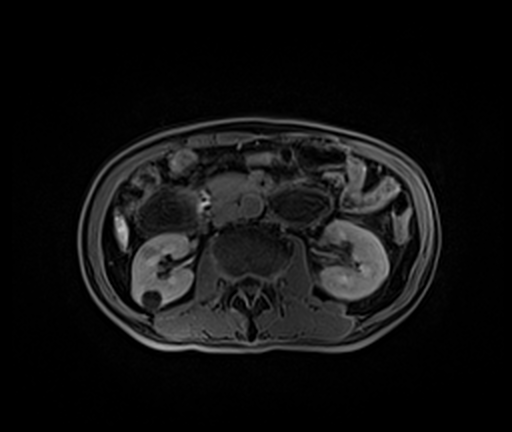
Hepatobiliary-phase MRI of the liver with Gd-EOB-DTPA, axial image.
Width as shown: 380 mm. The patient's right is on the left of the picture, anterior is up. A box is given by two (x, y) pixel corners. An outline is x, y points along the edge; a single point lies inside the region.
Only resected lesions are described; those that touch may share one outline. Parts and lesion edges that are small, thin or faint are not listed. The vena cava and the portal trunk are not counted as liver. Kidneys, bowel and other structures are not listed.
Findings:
- Liver: outline (116, 212) (119, 212) (123, 216) (123, 219) (125, 220) (125, 227) (127, 228) (127, 239) (125, 240) (125, 245) (123, 247) (118, 239) (118, 236) (116, 235) (116, 226) (114, 225) (114, 214)
- Right back muscle group (paraspinal): outline (210, 302) (218, 306) (231, 306) (241, 312) (247, 320) (245, 337) (206, 337) (203, 341) (176, 341) (164, 337) (156, 329) (156, 318) (160, 314) (185, 316) (190, 310) (205, 308)
- Left back muscle group (paraspinal): outline (288, 294) (295, 294) (310, 308) (335, 310) (336, 312) (345, 312) (346, 316) (353, 316) (353, 327) (343, 337) (266, 337) (260, 335) (260, 332) (256, 329) (254, 316) (262, 310) (269, 310) (270, 306) (279, 304) (280, 300)
No lesion that was later resected is cut by this slice.